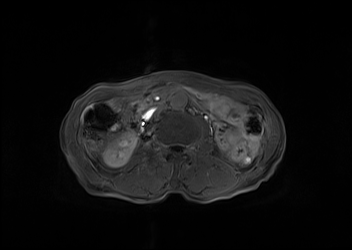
Hepatobiliary-phase MRI of the liver with Gd-EOB-DTPA, transverse slice.
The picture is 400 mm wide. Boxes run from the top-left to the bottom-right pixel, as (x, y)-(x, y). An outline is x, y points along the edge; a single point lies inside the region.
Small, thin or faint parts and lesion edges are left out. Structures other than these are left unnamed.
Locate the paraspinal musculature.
Right paraspinal musculature: (151, 179). The left paraspinal musculature is seen at outline (200, 159) (206, 161) (216, 170) (225, 171) (233, 175) (235, 177) (235, 181) (229, 186) (209, 193) (203, 193) (202, 190) (194, 191) (189, 189) (181, 177) (181, 170) (183, 167) (190, 166).